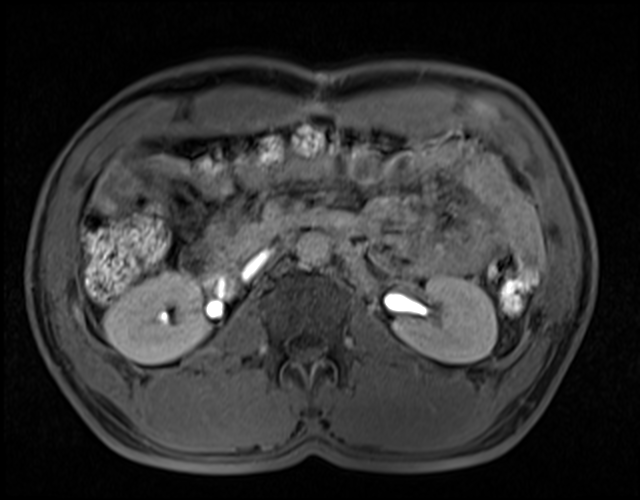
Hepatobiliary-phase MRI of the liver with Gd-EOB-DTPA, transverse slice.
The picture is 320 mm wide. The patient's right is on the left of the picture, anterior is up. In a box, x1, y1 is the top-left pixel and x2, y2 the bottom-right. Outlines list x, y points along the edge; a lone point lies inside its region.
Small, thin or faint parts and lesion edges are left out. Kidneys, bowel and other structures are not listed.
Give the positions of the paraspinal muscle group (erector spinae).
The right paraspinal muscle group (erector spinae) occupies outline 252,370 265,378 268,390 281,390 289,382 301,394 301,411 295,425 271,449 262,449 257,443 233,449 188,447 160,433 136,405 136,392 148,380 231,376. The left paraspinal muscle group (erector spinae) occupies outline 368,362 411,366 422,374 437,372 444,378 461,378 483,394 481,417 463,437 441,443 376,443 348,437 326,415 320,405 320,394 328,382 333,382 342,394 349,394.